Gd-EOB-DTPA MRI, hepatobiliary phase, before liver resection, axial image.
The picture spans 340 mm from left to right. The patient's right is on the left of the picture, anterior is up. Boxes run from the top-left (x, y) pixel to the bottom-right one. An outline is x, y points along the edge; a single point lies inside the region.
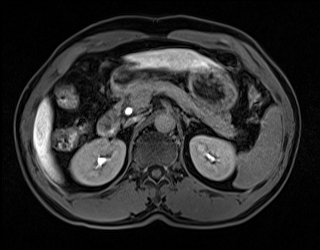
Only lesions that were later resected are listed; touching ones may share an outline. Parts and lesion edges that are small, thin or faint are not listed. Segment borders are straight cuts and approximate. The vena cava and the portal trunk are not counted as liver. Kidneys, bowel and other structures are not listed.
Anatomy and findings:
- Liver: outline 44,100 47,102 50,109 50,128 47,149 58,174 58,178 56,179 53,178 42,165 34,143 35,118 38,108 and box (127, 49) to (210, 69)
- Spleen: outline 272,106 274,106 279,112 280,118 281,134 278,157 271,170 260,182 252,186 238,187 233,183 238,175 239,155 246,154 254,147 262,130 262,120
- Right paraspinal muscle group (erector spinae): outline 131,183 134,183 139,190 152,189 155,196 153,200 148,196 144,204 145,208 135,214 130,211 129,216 125,218 109,220 91,218 80,214 71,206 71,202 76,198 102,202
- Left paraspinal muscle group (erector spinae): (160, 183) to (243, 218)
This slice passes through no resected lesion.